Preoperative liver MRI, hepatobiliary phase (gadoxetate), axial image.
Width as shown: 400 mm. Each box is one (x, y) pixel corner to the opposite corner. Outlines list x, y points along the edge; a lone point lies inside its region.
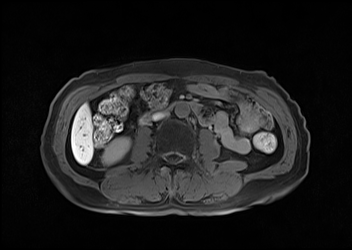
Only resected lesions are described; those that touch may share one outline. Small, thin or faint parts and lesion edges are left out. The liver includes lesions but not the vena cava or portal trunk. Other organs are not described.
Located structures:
- Liver: outline 87,102 92,125 92,155 86,164 81,164 75,158 71,148 71,133 72,124 78,110 83,103
- Right paraspinal muscle group: outline 149,171 153,174 155,171 165,173 165,178 167,179 158,200 147,201 138,195 137,203 123,203 116,198 110,198 103,192 102,185 109,177 143,175
- Left paraspinal muscle group: outline 179,173 187,173 191,177 193,174 201,175 202,177 203,175 221,173 236,174 238,184 233,193 214,201 206,202 207,195 203,195 196,200 184,200 173,189 175,176